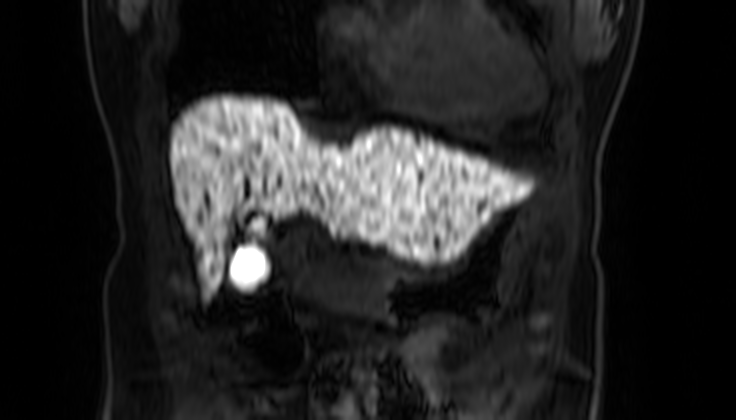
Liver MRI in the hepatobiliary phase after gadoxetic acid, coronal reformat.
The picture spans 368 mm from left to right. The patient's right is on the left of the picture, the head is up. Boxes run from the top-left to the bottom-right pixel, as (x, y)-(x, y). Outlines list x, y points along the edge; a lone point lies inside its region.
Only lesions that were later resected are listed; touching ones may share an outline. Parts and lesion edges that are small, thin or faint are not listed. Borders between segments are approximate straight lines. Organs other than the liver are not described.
{"segment II": "(392, 150)", "segment III": "(420, 215)", "segment IV": "(277, 166)", "segment V": "(205, 207)", "segment VIII": "(203, 134)"}
No lesion that was later resected is cut by this slice.